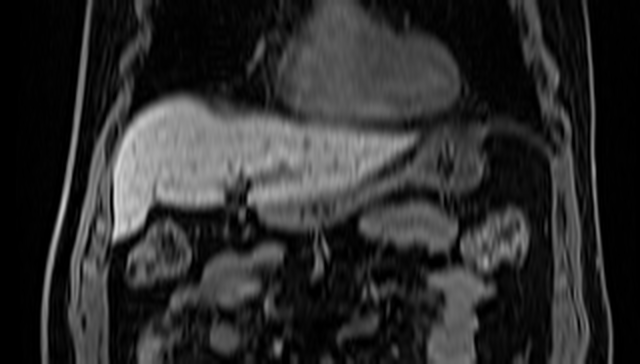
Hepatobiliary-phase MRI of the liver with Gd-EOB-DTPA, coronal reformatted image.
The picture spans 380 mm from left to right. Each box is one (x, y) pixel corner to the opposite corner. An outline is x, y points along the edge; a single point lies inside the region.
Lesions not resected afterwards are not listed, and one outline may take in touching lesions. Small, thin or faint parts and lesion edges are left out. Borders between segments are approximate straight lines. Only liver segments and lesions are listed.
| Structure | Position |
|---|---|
| S2 | outline 286,126 358,126 360,131 408,131 413,140 404,151 391,156 360,181 256,181 258,168 274,157 282,145 |
| S3 | outline 255,182 355,182 355,185 337,191 334,196 315,196 312,201 295,201 292,206 253,206 248,193 |
| S4 | outline 173,96 200,101 213,116 274,116 285,122 285,135 255,176 237,176 227,183 216,206 153,201 143,221 129,232 122,188 114,181 120,147 137,116 |
| S5 | outline 114,207 124,207 125,208 125,226 127,228 127,231 123,233 122,237 115,237 114,236 |